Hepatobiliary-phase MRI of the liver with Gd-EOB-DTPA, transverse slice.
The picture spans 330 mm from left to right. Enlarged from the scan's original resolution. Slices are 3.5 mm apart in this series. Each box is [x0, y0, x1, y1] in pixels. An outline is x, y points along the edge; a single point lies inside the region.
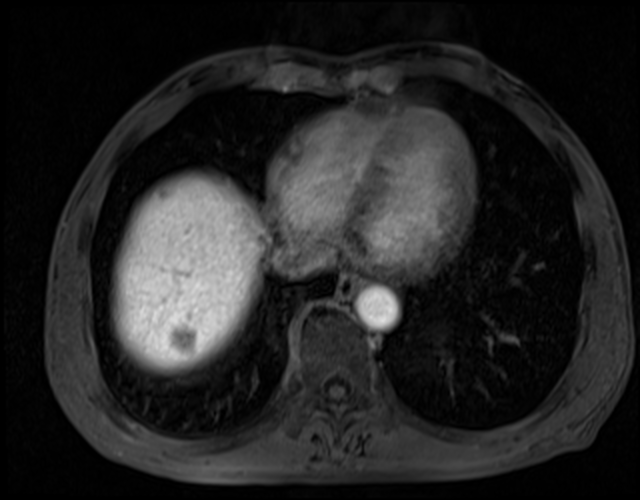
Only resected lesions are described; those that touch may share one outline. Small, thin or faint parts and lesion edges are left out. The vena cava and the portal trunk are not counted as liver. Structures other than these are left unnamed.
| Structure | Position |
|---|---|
| liver | outline 188,170 217,172 247,196 261,218 265,251 253,268 251,301 235,331 211,355 199,361 158,367 134,355 116,327 112,309 116,297 114,270 118,248 140,200 166,178 |
| focal liver lesion | outline 176,324 197,328 195,332 197,351 193,353 172,351 170,330; measuring 18 mm on this slice; hypointense relative to the liver |